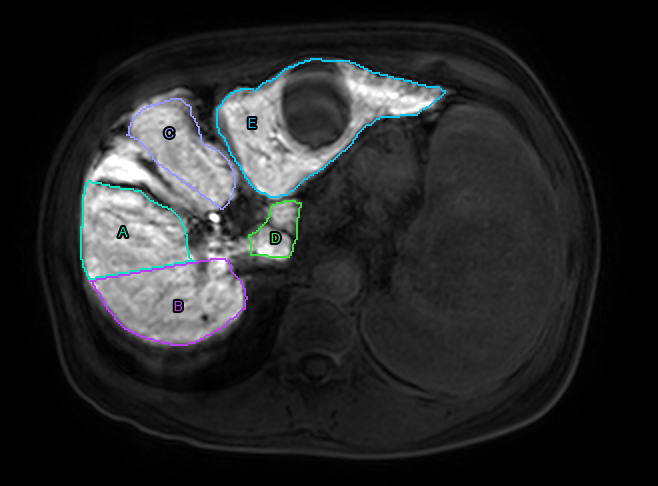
Preoperative liver MRI, hepatobiliary phase (gadoxetate), transverse slice, with lettered outlines.
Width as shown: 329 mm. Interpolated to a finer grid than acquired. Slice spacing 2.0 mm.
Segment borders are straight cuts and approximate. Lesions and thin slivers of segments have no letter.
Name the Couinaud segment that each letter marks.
A: segment V
B: segment VI
C: segment IV
D: segment I
E: segment III